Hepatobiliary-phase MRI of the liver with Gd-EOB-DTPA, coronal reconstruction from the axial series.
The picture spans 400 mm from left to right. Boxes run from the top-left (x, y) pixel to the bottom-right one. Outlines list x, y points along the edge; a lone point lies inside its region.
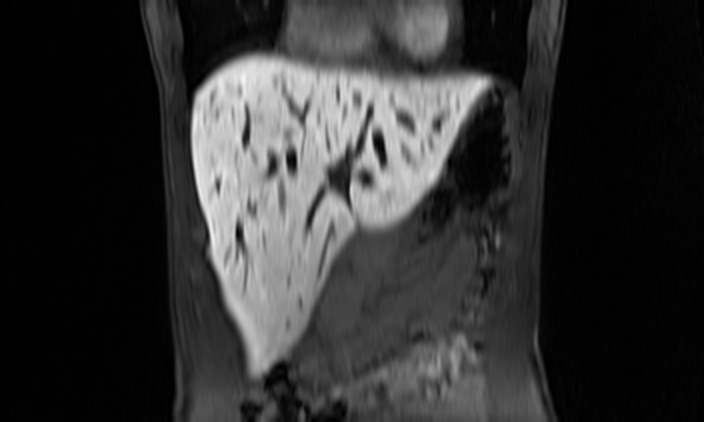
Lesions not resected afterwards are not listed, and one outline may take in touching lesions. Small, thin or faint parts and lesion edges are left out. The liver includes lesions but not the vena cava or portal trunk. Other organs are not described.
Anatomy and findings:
- Liver: (188, 53) to (493, 379)